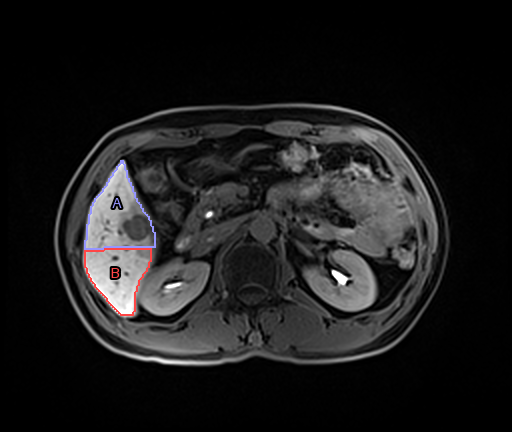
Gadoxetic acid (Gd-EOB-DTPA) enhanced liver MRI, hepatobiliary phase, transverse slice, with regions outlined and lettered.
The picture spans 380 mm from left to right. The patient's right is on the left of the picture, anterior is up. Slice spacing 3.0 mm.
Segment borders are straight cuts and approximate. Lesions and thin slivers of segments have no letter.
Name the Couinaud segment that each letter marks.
A: S5
B: S6